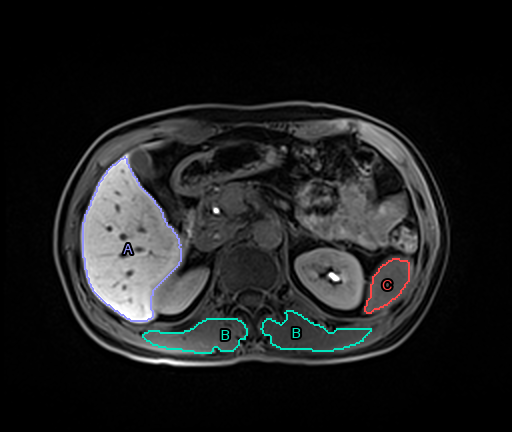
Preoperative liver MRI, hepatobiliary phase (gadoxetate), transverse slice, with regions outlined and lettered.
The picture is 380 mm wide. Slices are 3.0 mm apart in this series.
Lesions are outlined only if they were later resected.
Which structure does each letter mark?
A: liver
B: paraspinal muscle group
C: spleen